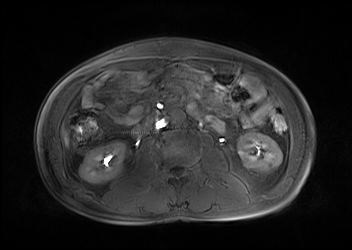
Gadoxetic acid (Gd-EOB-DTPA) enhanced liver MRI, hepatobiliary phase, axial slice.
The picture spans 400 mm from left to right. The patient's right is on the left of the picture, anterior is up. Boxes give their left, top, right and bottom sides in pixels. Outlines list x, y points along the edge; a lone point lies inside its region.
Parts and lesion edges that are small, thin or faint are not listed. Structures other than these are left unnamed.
{"right paraspinal musculature": "(144, 201)", "left paraspinal musculature": "(199, 198)"}